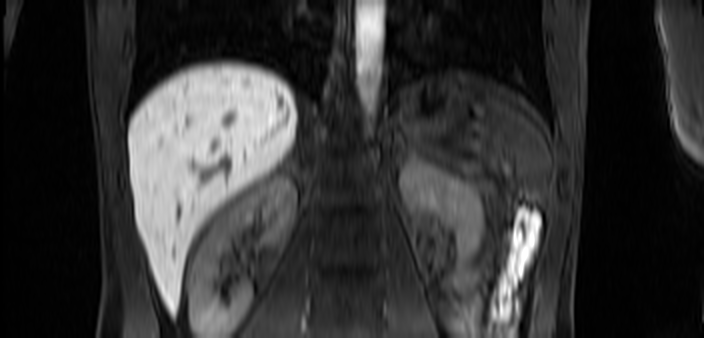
Liver MRI in the hepatobiliary phase after gadoxetic acid, coronal reconstruction from the axial series.
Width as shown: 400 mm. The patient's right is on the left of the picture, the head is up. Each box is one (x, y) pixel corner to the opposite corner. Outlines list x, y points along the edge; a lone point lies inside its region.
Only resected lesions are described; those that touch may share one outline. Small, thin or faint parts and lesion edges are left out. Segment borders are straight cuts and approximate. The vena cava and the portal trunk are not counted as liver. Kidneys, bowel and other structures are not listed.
{"liver": "outline 205,58 254,63 257,69 268,69 284,79 297,107 295,135 279,167 263,173 260,179 250,179 249,188 215,210 197,233 185,254 183,294 173,321 162,304 138,236 126,143 132,112 146,91 175,69 186,69 189,63 202,63", "spleen": "outline 487,95 508,95 513,101 513,109 522,111 535,130 543,133 547,162 538,179 530,178 528,170 498,131 488,130 494,122 488,114"}
This slice passes through no resected lesion.